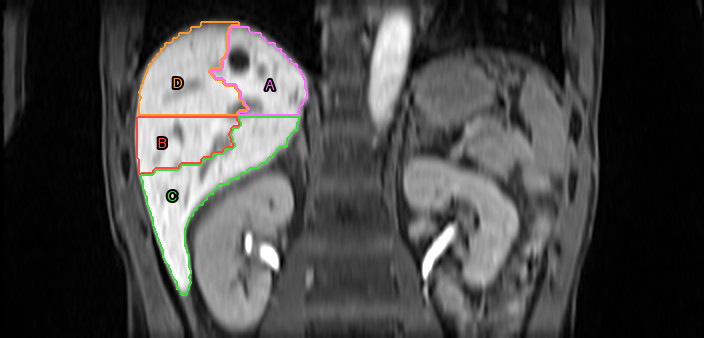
Gadoxetic acid (Gd-EOB-DTPA) enhanced liver MRI, hepatobiliary phase, coronal reformat, with regions outlined and lettered.
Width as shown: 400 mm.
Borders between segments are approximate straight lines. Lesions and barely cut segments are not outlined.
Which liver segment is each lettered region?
A: S7
B: S5
C: S6
D: S8